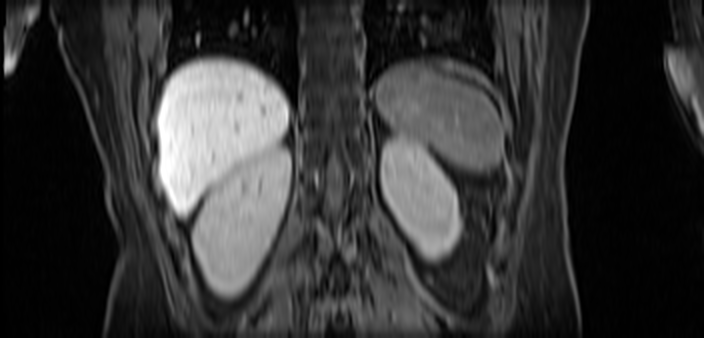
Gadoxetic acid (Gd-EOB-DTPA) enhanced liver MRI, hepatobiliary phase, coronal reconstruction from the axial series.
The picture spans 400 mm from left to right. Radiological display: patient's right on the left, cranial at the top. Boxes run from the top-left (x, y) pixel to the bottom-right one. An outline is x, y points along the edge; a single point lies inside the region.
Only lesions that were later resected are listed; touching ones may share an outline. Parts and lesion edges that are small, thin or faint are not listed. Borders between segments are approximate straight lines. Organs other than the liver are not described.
{"segment VI (right posterior section, inferior)": "(189, 163)", "segment VII (right posterior section, superior)": "(209, 94)"}
This slice passes through no resected lesion.